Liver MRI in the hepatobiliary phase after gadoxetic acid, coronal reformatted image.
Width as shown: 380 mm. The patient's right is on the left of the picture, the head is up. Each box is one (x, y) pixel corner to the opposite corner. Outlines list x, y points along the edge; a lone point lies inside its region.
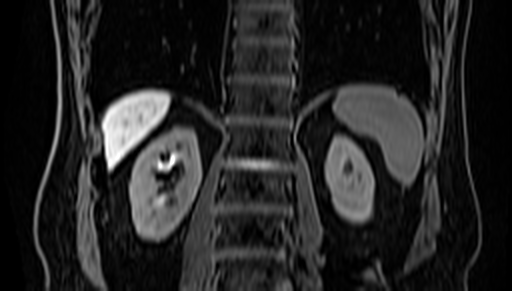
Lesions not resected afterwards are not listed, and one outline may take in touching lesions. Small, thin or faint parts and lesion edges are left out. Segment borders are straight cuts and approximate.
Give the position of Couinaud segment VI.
Outline 109,109 165,109 161,120 137,144 133,144 111,168 106,160 102,128.
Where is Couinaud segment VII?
Outline 143,89 158,89 161,93 166,93 169,98 169,103 167,107 166,108 112,108 112,106 121,97 128,97 131,93 140,93.
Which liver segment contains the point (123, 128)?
Couinaud segment VI.
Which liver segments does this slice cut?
Couinaud segments VI and VII.